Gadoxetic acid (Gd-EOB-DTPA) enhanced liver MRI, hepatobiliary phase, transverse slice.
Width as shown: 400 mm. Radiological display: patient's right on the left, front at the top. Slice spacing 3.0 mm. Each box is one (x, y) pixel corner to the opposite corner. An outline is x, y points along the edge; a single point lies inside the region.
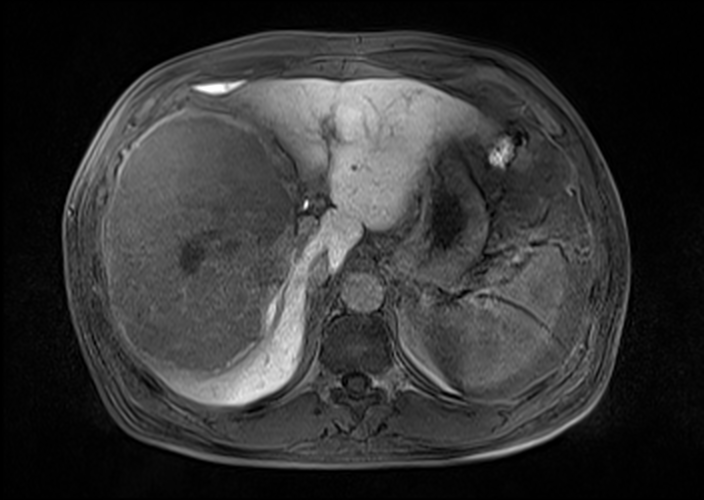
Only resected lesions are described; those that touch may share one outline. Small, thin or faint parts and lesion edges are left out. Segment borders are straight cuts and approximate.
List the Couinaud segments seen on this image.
S1, S3, S4, S5 and S6.
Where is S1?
Outline 330,210 341,210 361,224 359,239 347,250 337,271 328,271 327,249 322,249 309,263 304,261 306,246 318,233 324,214.
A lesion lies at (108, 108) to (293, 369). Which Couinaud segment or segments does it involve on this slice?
S5.
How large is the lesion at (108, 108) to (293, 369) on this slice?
About 148 mm.
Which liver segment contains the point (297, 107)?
S4.
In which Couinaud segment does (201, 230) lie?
S5.
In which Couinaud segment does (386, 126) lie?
S3.
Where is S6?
Outline 298,282 303,284 303,353 291,381 284,383 281,389 245,405 212,407 178,393 150,373 152,368.
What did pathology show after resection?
Hepatocellular carcinoma.